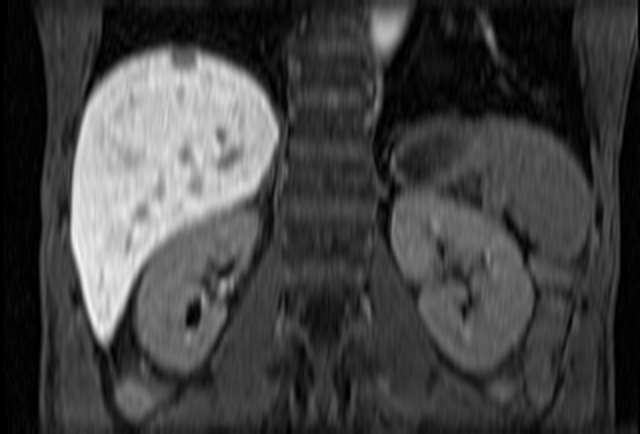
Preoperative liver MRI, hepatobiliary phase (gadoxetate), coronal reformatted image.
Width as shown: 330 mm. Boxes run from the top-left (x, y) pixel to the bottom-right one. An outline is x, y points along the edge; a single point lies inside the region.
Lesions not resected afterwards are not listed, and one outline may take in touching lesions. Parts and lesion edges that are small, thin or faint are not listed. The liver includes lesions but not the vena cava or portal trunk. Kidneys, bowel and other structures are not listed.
{"liver": "(68, 47) to (277, 352)", "spleen": "(476, 122) to (587, 257)", "liver lesion": "(170, 47) to (197, 74); 16 mm across on this slice; hypointense relative to the liver"}